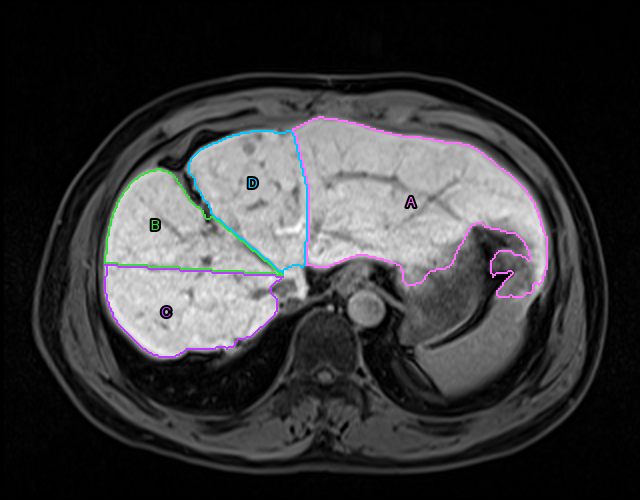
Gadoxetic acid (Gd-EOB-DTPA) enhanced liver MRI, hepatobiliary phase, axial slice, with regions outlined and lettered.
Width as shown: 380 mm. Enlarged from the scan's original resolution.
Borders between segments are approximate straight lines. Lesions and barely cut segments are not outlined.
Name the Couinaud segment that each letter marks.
A: segment II
B: segment VIII
C: segment VII
D: segment IV